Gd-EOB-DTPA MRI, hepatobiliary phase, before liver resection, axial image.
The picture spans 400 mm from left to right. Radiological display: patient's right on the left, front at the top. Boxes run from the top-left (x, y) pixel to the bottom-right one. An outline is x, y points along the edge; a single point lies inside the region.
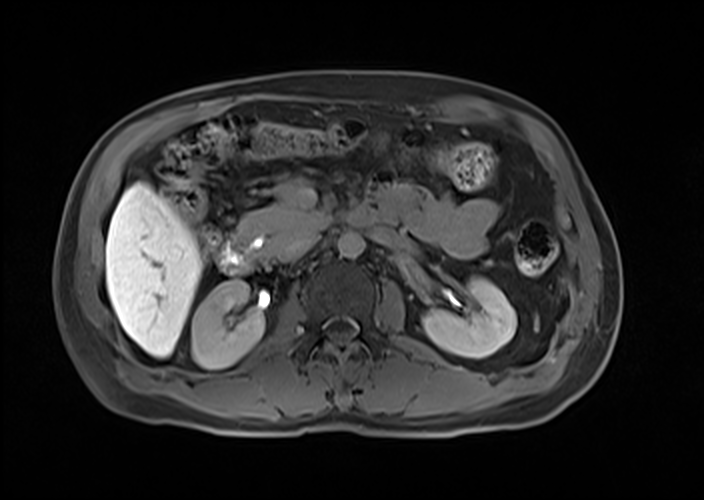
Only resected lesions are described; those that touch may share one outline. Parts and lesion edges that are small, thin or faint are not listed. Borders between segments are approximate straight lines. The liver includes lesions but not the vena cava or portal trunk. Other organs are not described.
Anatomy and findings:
- Liver: outline 134,182 149,186 169,204 191,236 205,270 199,276 189,315 169,357 150,355 126,333 106,287 108,226 118,200
- Right paraspinal muscle group (erector spinae): outline 276,358 308,366 316,362 331,364 335,370 335,385 327,394 327,405 319,411 295,417 283,413 266,417 220,409 204,401 196,391 198,384 245,376
- Left paraspinal muscle group (erector spinae): outline 378,358 403,358 434,368 469,370 487,380 487,391 467,405 441,413 408,415 374,411 360,403 360,394 350,381 348,368 354,360 371,362